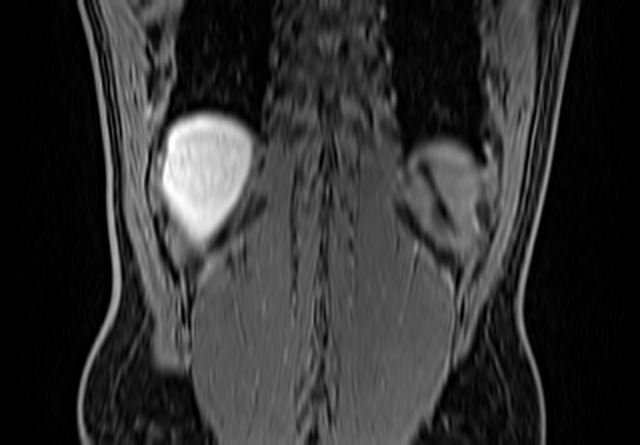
Preoperative liver MRI, hepatobiliary phase (gadoxetate), coronal reformatted image.
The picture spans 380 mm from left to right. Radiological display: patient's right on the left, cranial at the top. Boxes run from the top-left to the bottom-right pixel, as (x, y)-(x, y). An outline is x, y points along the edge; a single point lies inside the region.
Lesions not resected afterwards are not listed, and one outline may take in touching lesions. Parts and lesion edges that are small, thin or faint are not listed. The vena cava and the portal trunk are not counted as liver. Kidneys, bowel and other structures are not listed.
{"liver": "outline (201, 111) (210, 111) (213, 116) (228, 116) (230, 121) (236, 121) (247, 132) (249, 175) (243, 178) (241, 195) (235, 198) (235, 205) (223, 213) (223, 221) (215, 221) (209, 236) (202, 242) (195, 242) (186, 223) (172, 211) (166, 193) (160, 190) (160, 178) (168, 160) (166, 142) (176, 122) (183, 121) (185, 116) (198, 116)", "spleen": "outline (439, 157) (458, 157) (461, 165) (473, 178) (475, 185) (469, 188) (469, 200) (461, 203) (463, 211) (469, 213) (467, 221) (458, 221) (456, 213) (452, 211) (452, 203) (442, 190) (446, 183) (436, 180) (442, 175) (436, 170)"}
No resected lesion lies on this slice.